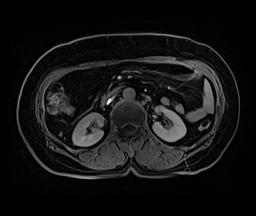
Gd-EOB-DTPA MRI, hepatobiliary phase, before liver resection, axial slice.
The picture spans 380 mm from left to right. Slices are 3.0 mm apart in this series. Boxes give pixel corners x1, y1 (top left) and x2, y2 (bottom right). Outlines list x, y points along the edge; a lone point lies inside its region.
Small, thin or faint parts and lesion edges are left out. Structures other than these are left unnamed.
{"right paraspinal muscle group": "x1=79 y1=142 x2=127 y2=168", "left paraspinal muscle group": "x1=132 y1=140 x2=182 y2=168"}